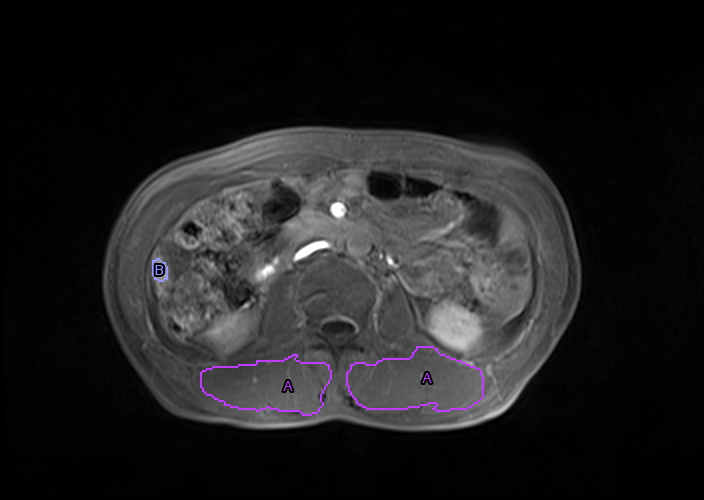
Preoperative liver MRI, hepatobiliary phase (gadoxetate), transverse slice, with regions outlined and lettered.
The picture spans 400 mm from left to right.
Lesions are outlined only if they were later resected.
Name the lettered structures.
A: back muscle group (paraspinal)
B: liver